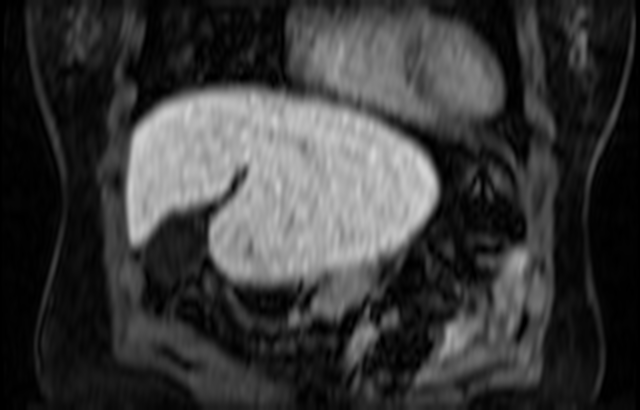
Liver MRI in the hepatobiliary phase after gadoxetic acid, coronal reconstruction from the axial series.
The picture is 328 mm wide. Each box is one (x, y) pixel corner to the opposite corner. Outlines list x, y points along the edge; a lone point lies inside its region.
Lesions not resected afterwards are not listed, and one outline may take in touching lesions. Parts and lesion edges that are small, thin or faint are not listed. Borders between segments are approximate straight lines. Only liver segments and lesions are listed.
S2 is seen at outline 319,96 346,96 357,109 370,109 373,116 386,116 393,130 400,130 403,137 412,137 415,144 422,144 429,156 284,156 289,143 296,143 304,135. S3 lies at outline 277,157 429,157 443,172 445,189 431,223 408,245 383,252 374,265 243,286 218,271 206,227 210,213 226,203 247,171 260,171. S4 lies at outline 211,82 256,82 259,89 308,96 315,107 303,135 288,143 283,156 247,170 226,198 189,204 186,211 173,204 148,238 140,213 124,196 128,145 149,109 181,89 208,89. S5 lies at outline 128,205 135,206 135,210 139,213 141,223 145,227 145,230 147,233 147,238 145,240 144,245 129,245 128,244 128,233 126,230 128,223 128,220 126,217.
No lesion that was later resected is cut by this slice.